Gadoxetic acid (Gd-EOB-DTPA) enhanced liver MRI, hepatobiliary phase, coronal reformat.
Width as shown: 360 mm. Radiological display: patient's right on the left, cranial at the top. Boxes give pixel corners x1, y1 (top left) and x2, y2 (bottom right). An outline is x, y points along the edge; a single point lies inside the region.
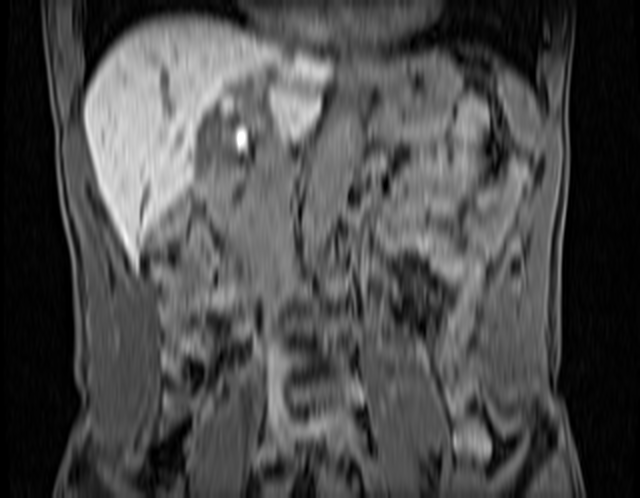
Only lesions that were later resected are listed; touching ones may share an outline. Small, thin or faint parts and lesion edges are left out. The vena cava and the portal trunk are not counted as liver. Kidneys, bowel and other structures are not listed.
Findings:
- Liver: outline 163,12 200,12 203,19 234,25 245,37 270,37 281,45 281,56 332,56 333,66 321,94 321,116 300,142 276,135 268,92 245,99 232,117 199,123 189,191 147,225 137,266 131,267 92,172 80,101 114,38 138,31
- Spleen: x1=498 y1=75 x2=539 y2=155
No lesion that was later resected is cut by this slice.